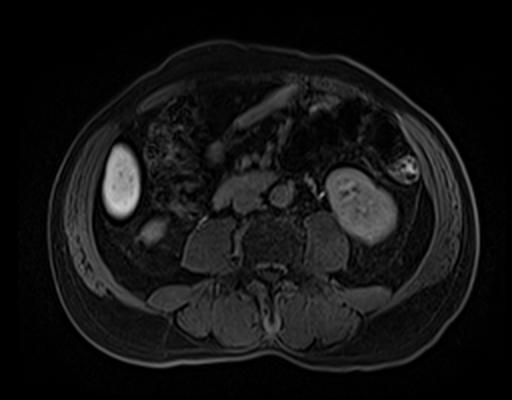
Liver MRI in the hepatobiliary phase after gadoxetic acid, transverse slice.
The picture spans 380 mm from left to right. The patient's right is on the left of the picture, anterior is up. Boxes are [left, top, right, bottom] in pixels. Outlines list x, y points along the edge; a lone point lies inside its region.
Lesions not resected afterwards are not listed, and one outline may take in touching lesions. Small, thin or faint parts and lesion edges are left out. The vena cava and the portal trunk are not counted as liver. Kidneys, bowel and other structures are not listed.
The liver is seen at outline 118,146 129,152 137,170 137,197 133,207 123,215 110,211 104,193 108,160 114,148. The right paraspinal muscle group is seen at outline 226,294 239,294 247,298 255,308 251,327 259,326 259,331 249,345 222,345 213,331 207,335 190,335 178,325 178,312 198,298 205,296 211,306 220,296. Left paraspinal muscle group: outline 292,294 303,294 306,306 312,300 323,296 330,302 355,310 359,315 353,329 343,339 327,345 322,345 321,335 314,337 307,347 288,345 282,337 282,298.